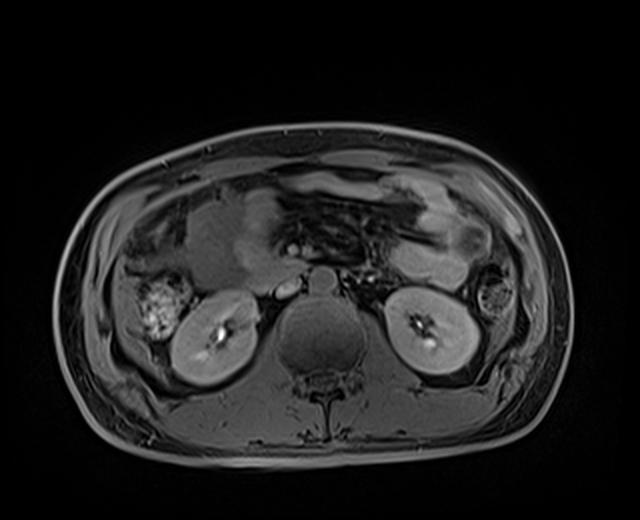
Gd-EOB-DTPA MRI, hepatobiliary phase, before liver resection, axial slice.
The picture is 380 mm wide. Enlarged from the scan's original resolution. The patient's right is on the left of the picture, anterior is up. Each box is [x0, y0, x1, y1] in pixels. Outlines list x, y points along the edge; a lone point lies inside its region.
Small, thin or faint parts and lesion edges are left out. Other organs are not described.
Right back muscle group (paraspinal): [166, 394, 319, 447]. The left back muscle group (paraspinal) is seen at [334, 388, 493, 437].